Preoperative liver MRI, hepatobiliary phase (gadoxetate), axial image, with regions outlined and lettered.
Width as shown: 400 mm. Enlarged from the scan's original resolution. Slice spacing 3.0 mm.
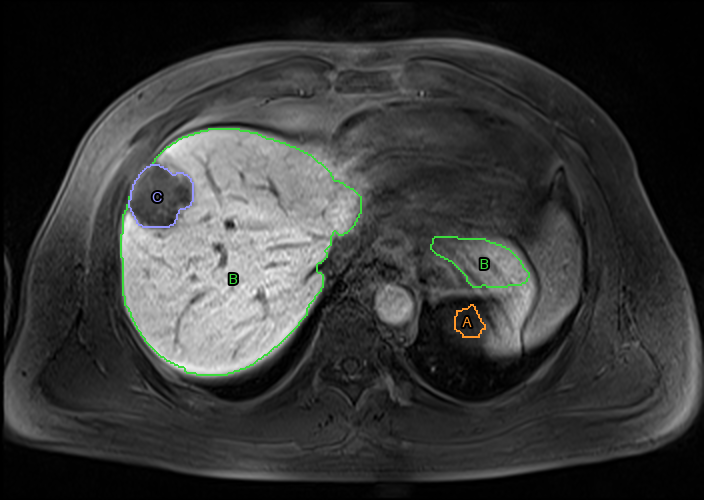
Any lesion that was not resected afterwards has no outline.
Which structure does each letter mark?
A: spleen
B: liver
C: hepatic lesion (later resected)